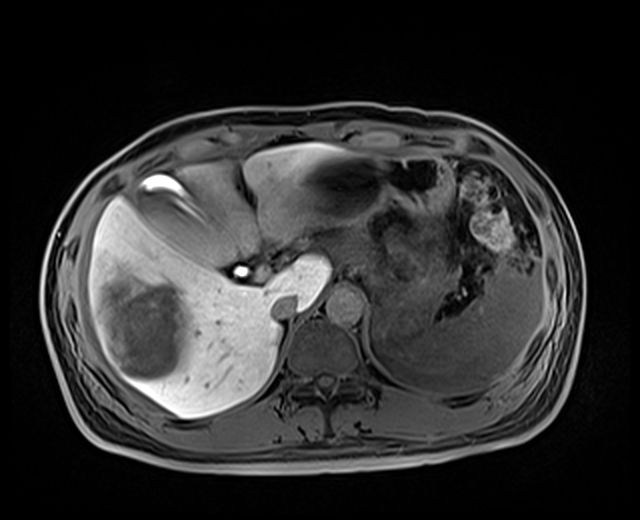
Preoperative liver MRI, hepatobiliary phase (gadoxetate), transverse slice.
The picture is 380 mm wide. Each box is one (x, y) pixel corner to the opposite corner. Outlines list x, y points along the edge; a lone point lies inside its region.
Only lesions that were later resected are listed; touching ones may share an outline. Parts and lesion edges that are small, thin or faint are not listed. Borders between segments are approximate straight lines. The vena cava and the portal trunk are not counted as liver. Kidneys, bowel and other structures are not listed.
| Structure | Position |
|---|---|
| liver | outline 118,198 174,250 215,270 238,286 265,288 274,276 302,256 321,258 329,266 325,285 305,309 298,311 296,298 289,295 273,302 269,315 277,324 275,361 267,379 253,395 209,415 180,417 120,375 106,359 92,319 90,264 100,218 108,204 and point (215, 181) and outline 308,142 335,146 343,150 343,155 324,159 305,174 301,195 289,214 289,229 281,237 276,237 268,233 258,219 258,196 244,177 244,164 258,152 |
| spleen | outline 500,264 511,266 521,274 523,291 509,317 469,365 455,373 416,373 394,357 394,346 419,344 422,332 435,328 444,320 451,322 459,318 472,302 485,298 488,294 484,278 |
| focal liver lesion | outline 120,264 127,264 144,280 151,280 154,284 171,280 185,290 183,297 193,322 193,337 191,357 179,375 147,383 132,381 120,375 106,359 96,335 90,298 98,282; in Couinaud segments V and VI; 75 mm across on this slice; darker than the surrounding parenchyma |